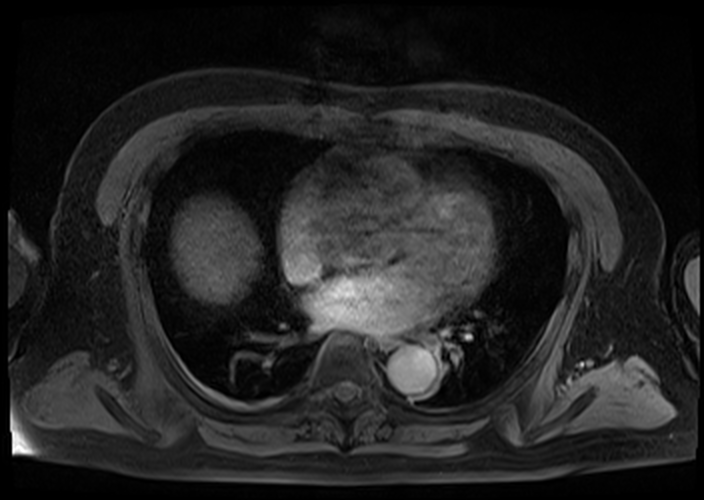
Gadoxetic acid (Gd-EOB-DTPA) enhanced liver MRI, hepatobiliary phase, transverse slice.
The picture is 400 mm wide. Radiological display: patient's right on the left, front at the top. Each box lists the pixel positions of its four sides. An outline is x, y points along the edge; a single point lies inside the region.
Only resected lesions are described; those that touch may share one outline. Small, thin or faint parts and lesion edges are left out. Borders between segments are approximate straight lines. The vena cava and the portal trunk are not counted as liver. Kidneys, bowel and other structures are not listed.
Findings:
- Liver: outline (200, 200) (223, 204) (249, 230) (255, 244) (255, 261) (241, 293) (225, 303) (198, 295) (184, 281) (174, 259) (174, 238) (180, 216) (190, 204)
No resected lesion lies on this slice.